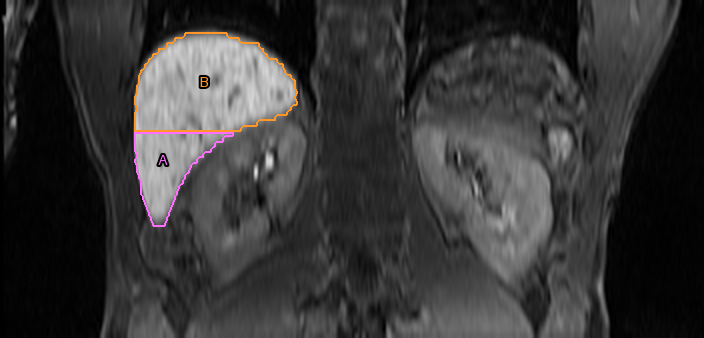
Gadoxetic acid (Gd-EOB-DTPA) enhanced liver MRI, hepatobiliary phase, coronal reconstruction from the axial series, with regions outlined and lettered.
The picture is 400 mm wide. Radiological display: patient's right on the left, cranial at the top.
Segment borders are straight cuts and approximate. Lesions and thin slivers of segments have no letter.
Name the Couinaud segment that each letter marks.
A: segment 6
B: segment 7